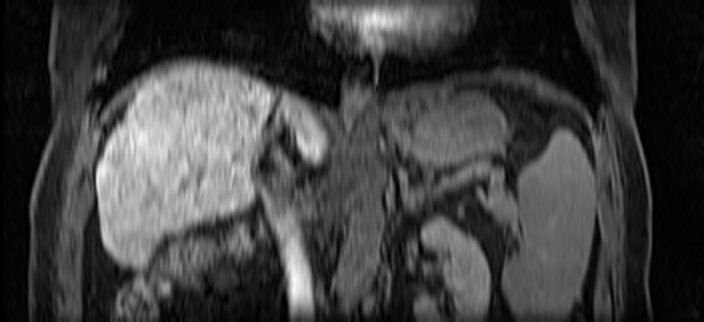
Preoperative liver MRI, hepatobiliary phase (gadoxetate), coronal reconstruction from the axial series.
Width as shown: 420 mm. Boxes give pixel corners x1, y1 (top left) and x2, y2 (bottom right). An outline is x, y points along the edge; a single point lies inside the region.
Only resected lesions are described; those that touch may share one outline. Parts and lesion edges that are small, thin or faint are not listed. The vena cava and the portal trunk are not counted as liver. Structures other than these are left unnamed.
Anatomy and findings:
- Liver: outline 175,65 228,65 240,75 252,75 271,91 273,109 265,117 257,159 249,167 255,199 240,210 185,215 181,230 161,230 155,237 145,257 146,266 133,266 131,261 121,261 104,250 96,189 98,162 104,142 124,119 136,91 157,70 173,70 and outline 284,96 299,96 309,106 315,124 323,127 327,139 323,142 320,160 305,160 300,154 284,112 278,109
- Spleen: outline 557,136 572,136 585,157 593,182 593,230 589,232 587,255 569,303 569,315 561,321 522,321 504,285 524,245 522,182
This slice passes through no resected lesion.